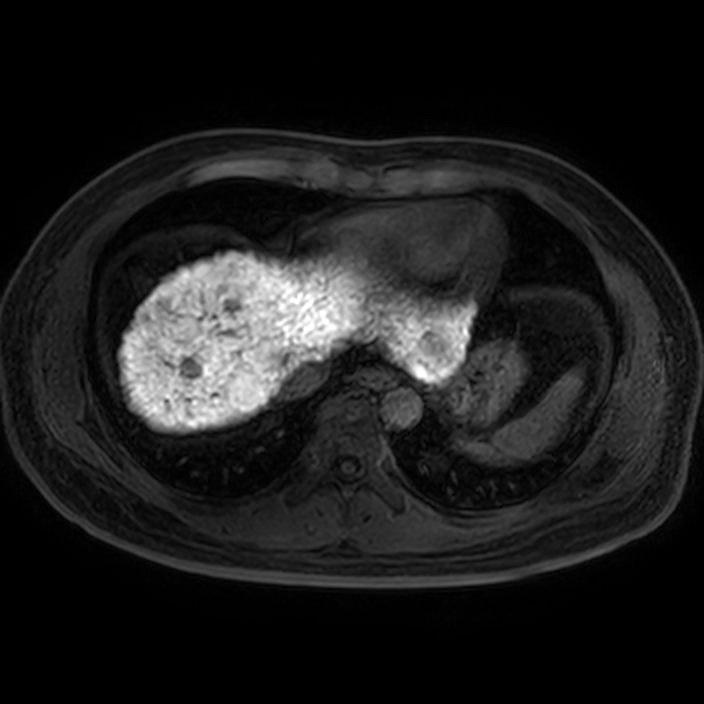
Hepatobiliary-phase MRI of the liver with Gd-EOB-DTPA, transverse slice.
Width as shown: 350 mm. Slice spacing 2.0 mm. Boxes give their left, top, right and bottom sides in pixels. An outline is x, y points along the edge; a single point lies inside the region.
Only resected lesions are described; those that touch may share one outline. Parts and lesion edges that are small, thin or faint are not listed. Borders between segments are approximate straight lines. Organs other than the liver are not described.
S2: outline (322, 260) (347, 262) (371, 276) (384, 294) (405, 296) (430, 312) (451, 310) (471, 294) (477, 319) (457, 367) (443, 381) (420, 381) (377, 337) (348, 337) (319, 357) (298, 361) (262, 264) (291, 270). S4 lies at outline (230, 254) (249, 258) (263, 268) (297, 358) (297, 363) (283, 375) (144, 311) (154, 294) (182, 270). S7 occupies outline (268, 394) (269, 397) (255, 409) (227, 421) (187, 429) (166, 427). S8 lies at outline (140, 310) (279, 376) (275, 389) (267, 395) (165, 427) (154, 425) (132, 405) (122, 373) (124, 336) (132, 329).
No resected lesion lies on this slice.